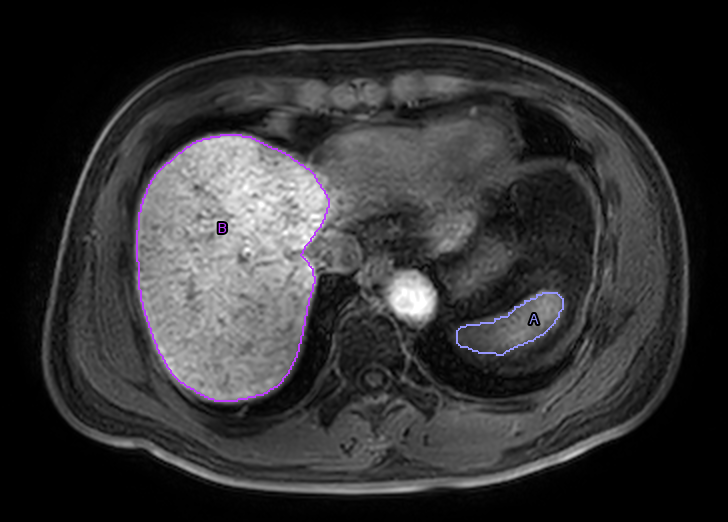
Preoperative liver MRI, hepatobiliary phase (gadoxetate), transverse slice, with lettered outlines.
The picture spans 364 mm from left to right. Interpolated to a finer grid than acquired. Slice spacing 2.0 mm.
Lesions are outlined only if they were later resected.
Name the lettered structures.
A: spleen
B: liver